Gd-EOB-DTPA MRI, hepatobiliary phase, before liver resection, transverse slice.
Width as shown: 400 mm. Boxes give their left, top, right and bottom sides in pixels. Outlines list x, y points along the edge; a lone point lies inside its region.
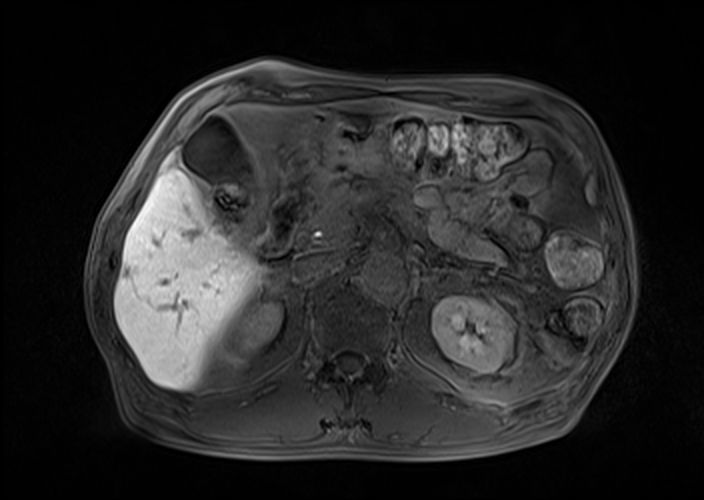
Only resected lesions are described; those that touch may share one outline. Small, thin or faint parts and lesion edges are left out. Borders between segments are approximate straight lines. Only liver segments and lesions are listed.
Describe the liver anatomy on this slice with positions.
Segment 5 occupies outline (168, 154) (175, 154) (175, 167) (197, 188) (203, 221) (209, 231) (221, 238) (230, 250) (251, 262) (251, 279) (247, 283) (118, 283) (124, 238) (138, 217) (158, 177) (158, 168). Segment 6: outline (118, 284) (249, 284) (249, 291) (239, 300) (239, 305) (205, 354) (199, 379) (190, 383) (187, 389) (172, 389) (160, 387) (150, 379) (124, 337) (114, 311) (114, 292).